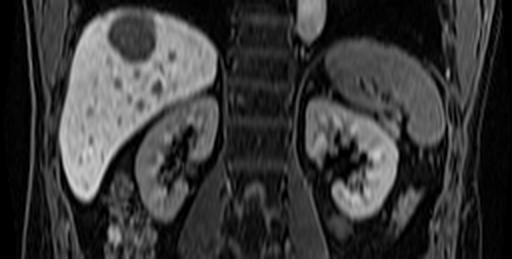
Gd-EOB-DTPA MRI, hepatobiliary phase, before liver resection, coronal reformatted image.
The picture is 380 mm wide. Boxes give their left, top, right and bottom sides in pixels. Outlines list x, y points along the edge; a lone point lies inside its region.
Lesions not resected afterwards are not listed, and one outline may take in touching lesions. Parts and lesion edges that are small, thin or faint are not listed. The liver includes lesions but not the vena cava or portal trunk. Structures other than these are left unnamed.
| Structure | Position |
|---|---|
| liver | left=60, top=8, right=215, bottom=201 |
| spleen | left=326, top=45, right=443, bottom=145 |
| hepatic lesion 1 | left=98, top=12, right=107, bottom=19; longest diameter 7 mm here; darker than the surrounding parenchyma |
| hepatic lesion 2 | left=106, top=8, right=157, bottom=68; measuring 48 mm on this slice; hypointense to the surrounding liver |